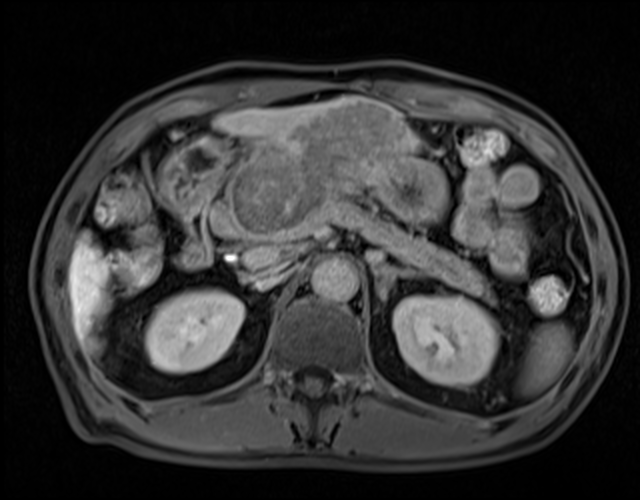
Preoperative liver MRI, hepatobiliary phase (gadoxetate), transverse slice.
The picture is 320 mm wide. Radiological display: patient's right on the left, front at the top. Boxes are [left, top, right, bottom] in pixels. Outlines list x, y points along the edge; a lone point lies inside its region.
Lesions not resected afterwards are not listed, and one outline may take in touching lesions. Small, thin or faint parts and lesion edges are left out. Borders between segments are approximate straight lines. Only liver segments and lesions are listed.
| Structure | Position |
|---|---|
| Couinaud segment III | (287, 187) |
| Couinaud segment V | (88, 272) |
| Couinaud segment VI | (86, 314) |
| hepatic lesion | [230, 98, 411, 235]; in Couinaud segment III; 97 mm across on this slice; hypointense to the surrounding liver |